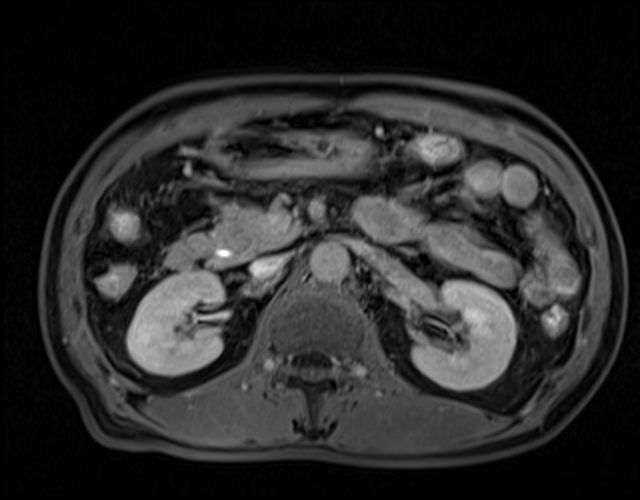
Gadoxetic acid (Gd-EOB-DTPA) enhanced liver MRI, hepatobiliary phase, axial slice.
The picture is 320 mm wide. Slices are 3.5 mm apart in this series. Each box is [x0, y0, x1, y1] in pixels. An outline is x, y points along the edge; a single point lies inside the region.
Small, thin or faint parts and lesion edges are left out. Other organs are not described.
Anatomy and findings:
- Right paraspinal musculature: outline 254,384 303,394 305,417 293,424 295,435 291,439 248,439 233,445 212,445 178,437 144,413 146,404 193,398 216,390 249,388
- Left paraspinal musculature: outline 360,388 387,390 388,394 471,410 487,420 487,427 467,439 427,451 336,445 330,441 332,428 320,423 322,400